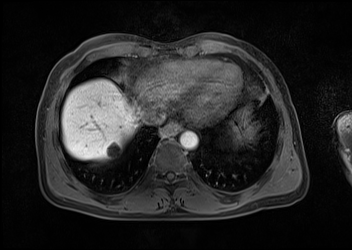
Gd-EOB-DTPA MRI, hepatobiliary phase, before liver resection, axial image.
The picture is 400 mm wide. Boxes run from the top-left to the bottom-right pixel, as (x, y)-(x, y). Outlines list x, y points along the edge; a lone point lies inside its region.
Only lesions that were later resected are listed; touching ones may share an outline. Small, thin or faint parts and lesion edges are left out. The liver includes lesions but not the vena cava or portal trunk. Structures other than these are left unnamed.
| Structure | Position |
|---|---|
| liver | (61, 79)-(140, 161) |